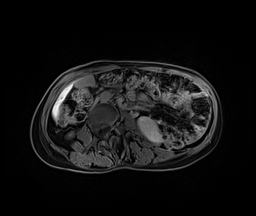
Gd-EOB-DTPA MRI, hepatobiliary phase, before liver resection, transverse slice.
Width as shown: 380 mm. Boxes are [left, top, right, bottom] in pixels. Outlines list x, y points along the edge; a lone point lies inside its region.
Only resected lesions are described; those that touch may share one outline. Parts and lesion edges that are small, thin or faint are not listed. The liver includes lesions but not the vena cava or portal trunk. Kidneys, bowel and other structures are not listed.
{"liver": "outline 69,86 70,86 70,88 67,92 67,93 65,95 65,96 63,98 63,99 60,102 60,103 58,106 58,108 57,109 56,116 55,117 53,114 53,108 54,107 54,105 55,104 57,99 59,97 60,94", "paraspinal muscle group (erector spinae)": "[70, 150, 112, 168] and [124, 139, 129, 158] and [130, 142, 174, 164]"}
This slice passes through no resected lesion.